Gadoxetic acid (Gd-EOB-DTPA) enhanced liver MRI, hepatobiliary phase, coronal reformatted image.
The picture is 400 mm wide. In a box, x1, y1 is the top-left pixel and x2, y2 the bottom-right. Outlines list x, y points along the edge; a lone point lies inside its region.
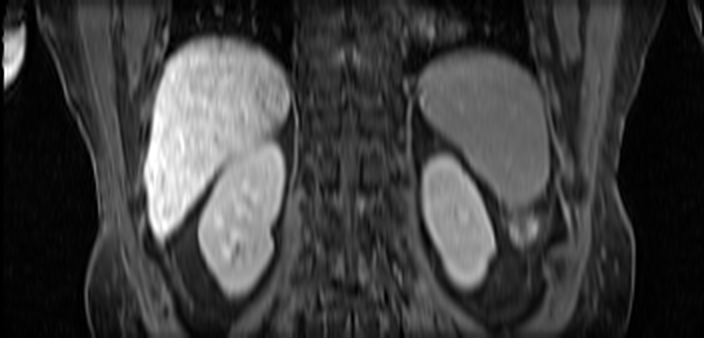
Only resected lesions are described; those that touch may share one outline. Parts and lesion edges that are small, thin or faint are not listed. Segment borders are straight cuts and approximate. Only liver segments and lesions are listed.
Couinaud segment VI is seen at outline 152,116 282,116 283,120 262,142 237,152 235,157 227,157 207,180 179,225 164,242 159,242 148,215 148,186 144,178. Couinaud segment VII occupies x1=152 y1=37 x2=289 y2=116.